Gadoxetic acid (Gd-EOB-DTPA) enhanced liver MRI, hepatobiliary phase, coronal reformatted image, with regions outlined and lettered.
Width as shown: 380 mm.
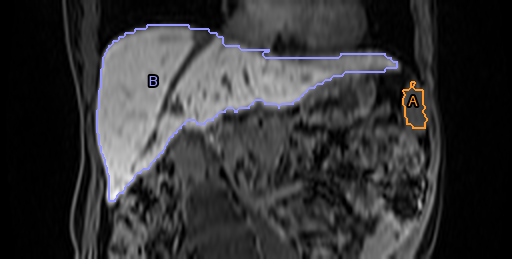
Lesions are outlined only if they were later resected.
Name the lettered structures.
A: spleen
B: liver